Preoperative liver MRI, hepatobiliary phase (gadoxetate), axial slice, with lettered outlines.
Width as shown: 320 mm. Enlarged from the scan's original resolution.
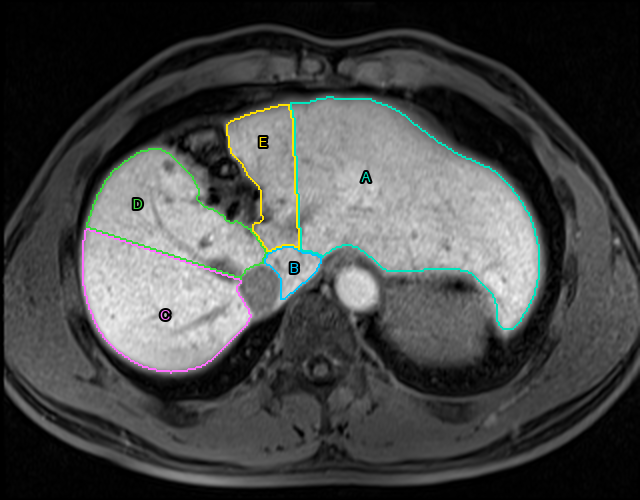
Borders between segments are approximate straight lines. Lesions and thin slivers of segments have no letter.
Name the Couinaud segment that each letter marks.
A: Couinaud segment II
B: Couinaud segment I
C: Couinaud segment VII
D: Couinaud segment VIII
E: Couinaud segment IV